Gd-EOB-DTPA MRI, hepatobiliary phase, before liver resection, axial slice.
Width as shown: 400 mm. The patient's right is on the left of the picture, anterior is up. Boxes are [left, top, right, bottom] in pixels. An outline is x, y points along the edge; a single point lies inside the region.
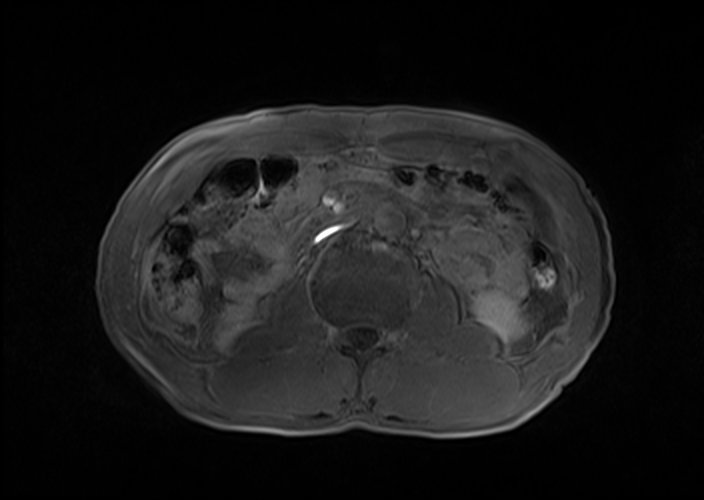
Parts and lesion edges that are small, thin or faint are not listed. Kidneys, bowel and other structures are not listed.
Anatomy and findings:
- Right paraspinal musculature: outline 300,346 319,348 353,366 353,393 345,399 340,397 333,411 305,415 246,413 224,405 210,393 208,380 212,366 269,360 291,354
- Left paraspinal musculature: outline 400,354 429,354 434,360 501,360 509,370 515,401 505,415 489,423 424,423 421,419 376,413 376,400 369,395 364,397 364,374 376,362 389,362 392,356